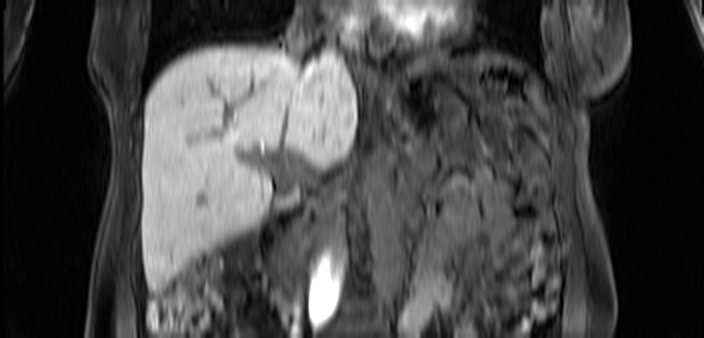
Gd-EOB-DTPA MRI, hepatobiliary phase, before liver resection, coronal reconstruction from the axial series.
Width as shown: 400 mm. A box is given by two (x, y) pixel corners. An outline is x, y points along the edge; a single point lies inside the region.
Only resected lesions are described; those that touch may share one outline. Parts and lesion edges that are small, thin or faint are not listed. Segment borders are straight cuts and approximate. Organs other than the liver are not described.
Segment I lies at outline (325, 52) (336, 53) (341, 59) (341, 67) (353, 80) (357, 96) (357, 135) (353, 151) (340, 163) (313, 163) (298, 146) (298, 133) (312, 93) (310, 59) (320, 58). Segment IV occupies outline (301, 42) (309, 43) (308, 47) (303, 48) (303, 62) (311, 64) (311, 93) (297, 136) (294, 136) (304, 83). Segment V is seen at (142, 164)-(271, 289). Segment VIII: (142, 42)-(303, 163).
No resected lesion lies on this slice.